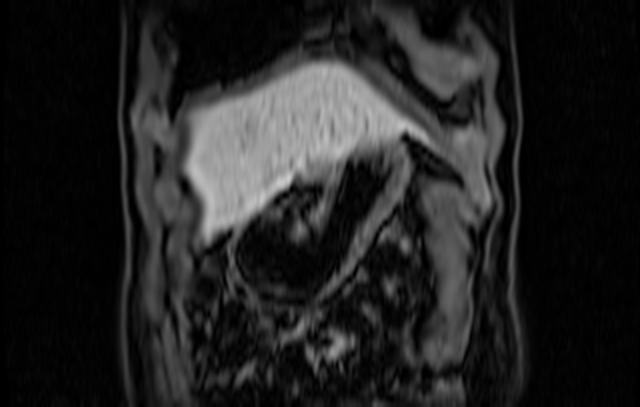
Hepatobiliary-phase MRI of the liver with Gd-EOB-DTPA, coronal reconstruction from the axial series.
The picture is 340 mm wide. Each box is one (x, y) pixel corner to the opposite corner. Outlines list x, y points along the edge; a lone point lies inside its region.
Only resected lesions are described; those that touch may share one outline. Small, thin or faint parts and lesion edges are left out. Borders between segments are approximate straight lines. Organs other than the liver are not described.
{"S2": "(334, 92)", "S3": "(320, 143)", "S4": "(246, 145)", "liver lesion": "(300, 153) to (333, 186); measuring 23 mm on this slice; hypointense to the surrounding liver"}